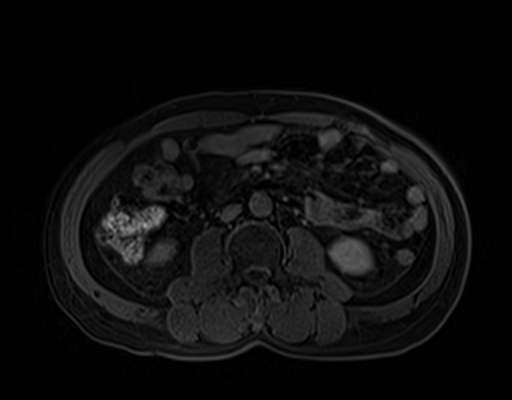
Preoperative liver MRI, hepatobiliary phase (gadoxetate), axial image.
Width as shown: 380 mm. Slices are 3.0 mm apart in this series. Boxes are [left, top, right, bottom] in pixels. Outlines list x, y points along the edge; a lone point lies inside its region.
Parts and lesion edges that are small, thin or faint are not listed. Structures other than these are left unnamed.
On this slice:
- Right paraspinal muscle group (erector spinae): [168, 296, 247, 341]
- Left paraspinal muscle group (erector spinae): [268, 288, 345, 343]